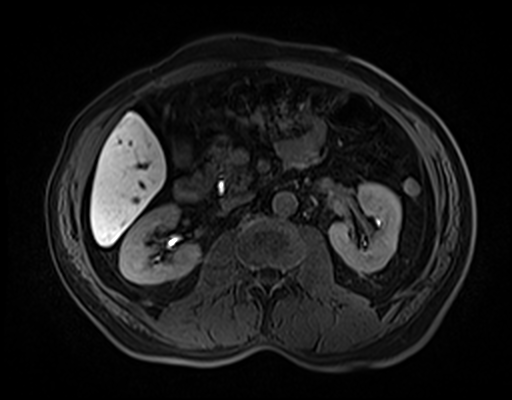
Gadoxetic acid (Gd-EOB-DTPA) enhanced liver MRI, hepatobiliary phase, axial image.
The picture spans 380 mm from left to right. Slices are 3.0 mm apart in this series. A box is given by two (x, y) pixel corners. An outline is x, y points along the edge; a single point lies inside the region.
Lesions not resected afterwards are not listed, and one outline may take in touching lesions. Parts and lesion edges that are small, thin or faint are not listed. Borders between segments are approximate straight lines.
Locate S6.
Outline (138, 190) (157, 191) (113, 243) (109, 245) (98, 243) (94, 237) (92, 222) (90, 221) (92, 194) (94, 192) (125, 194) (126, 192) (137, 192).
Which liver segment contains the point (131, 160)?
S5.
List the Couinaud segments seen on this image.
S5 and S6.
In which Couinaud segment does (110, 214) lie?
S6.